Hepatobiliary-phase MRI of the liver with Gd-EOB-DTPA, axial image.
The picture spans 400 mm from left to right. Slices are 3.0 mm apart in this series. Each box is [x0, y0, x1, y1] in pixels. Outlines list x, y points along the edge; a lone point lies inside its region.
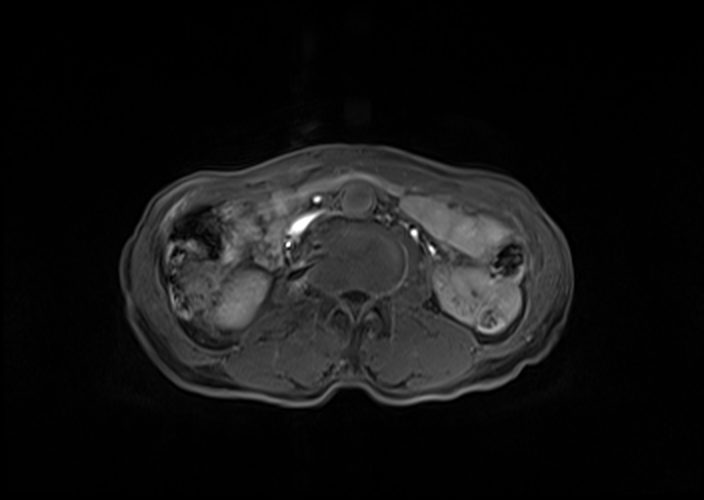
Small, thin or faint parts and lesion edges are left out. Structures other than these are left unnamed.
{"right paraspinal musculature": "[232, 318, 339, 389]", "left paraspinal musculature": "[364, 320, 473, 387]"}